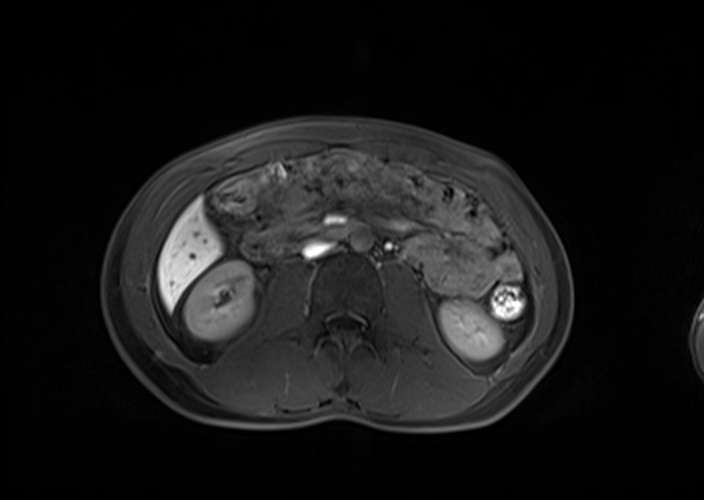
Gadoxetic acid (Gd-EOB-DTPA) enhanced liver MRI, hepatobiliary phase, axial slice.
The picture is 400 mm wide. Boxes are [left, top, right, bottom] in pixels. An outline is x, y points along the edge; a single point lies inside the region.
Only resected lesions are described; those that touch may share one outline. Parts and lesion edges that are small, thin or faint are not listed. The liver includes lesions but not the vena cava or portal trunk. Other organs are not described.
On this slice:
- Liver: outline 198,196 203,196 203,215 215,230 223,246 223,255 191,280 170,315 158,291 158,256 180,214
- Right paraspinal muscle group: outline 276,346 287,346 288,350 297,348 306,358 321,356 329,360 335,376 333,393 313,407 266,409 218,397 202,381 200,370 204,364 255,356 275,350
- Left paraspinal muscle group: outline 394,356 409,358 410,362 430,370 475,376 476,380 483,380 483,389 473,401 441,413 390,415 364,409 354,397 354,368 362,360 377,358 385,364
This slice passes through no resected lesion.